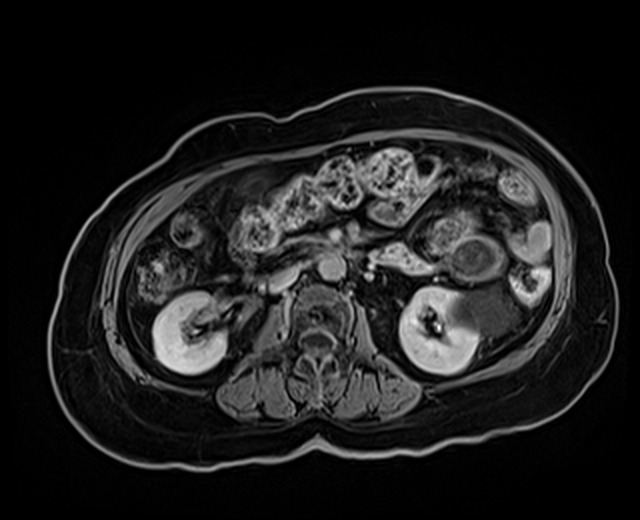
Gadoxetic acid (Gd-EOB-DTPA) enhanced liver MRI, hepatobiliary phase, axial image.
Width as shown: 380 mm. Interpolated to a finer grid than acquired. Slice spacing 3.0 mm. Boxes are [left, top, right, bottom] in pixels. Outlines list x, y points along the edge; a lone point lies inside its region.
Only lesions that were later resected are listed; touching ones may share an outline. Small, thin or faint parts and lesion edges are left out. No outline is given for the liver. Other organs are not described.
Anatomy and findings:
- Right paraspinal muscle group: [216, 368, 307, 419]
- Left paraspinal muscle group: [320, 370, 421, 419]